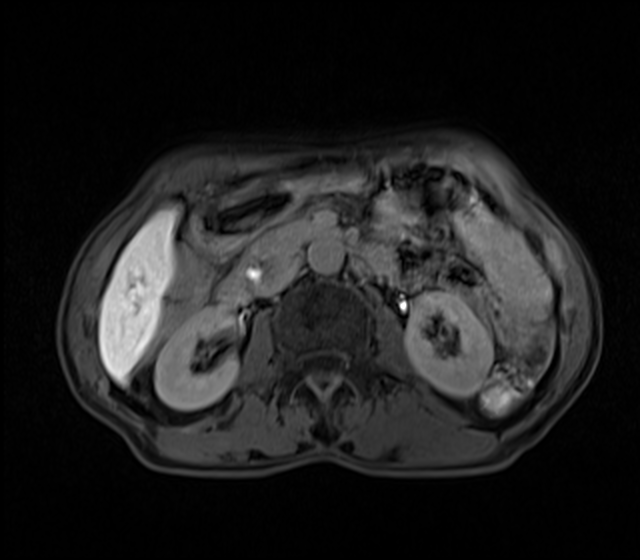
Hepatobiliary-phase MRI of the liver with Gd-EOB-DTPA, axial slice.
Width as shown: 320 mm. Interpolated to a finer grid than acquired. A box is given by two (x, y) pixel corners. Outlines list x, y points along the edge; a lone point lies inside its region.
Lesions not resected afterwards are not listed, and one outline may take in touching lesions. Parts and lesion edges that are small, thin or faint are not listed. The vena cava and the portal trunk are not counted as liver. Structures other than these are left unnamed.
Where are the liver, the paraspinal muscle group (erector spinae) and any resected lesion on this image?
The liver occupies outline (166, 202) (181, 202) (183, 215) (173, 228) (173, 271) (161, 292) (161, 319) (153, 339) (120, 385) (102, 363) (102, 302) (126, 246). The right paraspinal muscle group (erector spinae) is seen at (162, 396)-(309, 459). The left paraspinal muscle group (erector spinae) is seen at (336, 394)-(493, 459).